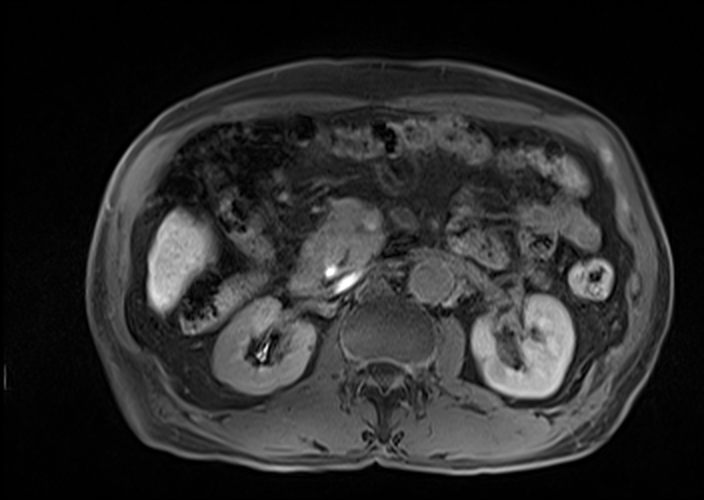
Liver MRI in the hepatobiliary phase after gadoxetic acid, transverse slice.
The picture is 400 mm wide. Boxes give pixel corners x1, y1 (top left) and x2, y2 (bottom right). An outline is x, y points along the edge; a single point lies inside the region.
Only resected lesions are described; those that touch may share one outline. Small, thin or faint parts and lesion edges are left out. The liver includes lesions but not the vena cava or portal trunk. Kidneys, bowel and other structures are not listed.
The liver lies at x1=150 y1=210 x2=209 y2=309. Right paraspinal muscle group: x1=222 y1=394 x2=373 y2=453. The left paraspinal muscle group occupies x1=388 y1=400 x2=547 y2=457.